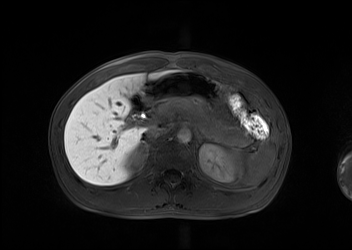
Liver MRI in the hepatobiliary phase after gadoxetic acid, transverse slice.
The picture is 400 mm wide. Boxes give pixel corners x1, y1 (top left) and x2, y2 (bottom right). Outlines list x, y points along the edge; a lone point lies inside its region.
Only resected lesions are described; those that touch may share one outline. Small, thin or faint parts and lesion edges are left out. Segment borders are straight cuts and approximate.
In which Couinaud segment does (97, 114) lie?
Segment 8.
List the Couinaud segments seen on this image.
Segments 3, 4, 7 and 8.
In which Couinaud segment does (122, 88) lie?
Segment 4.